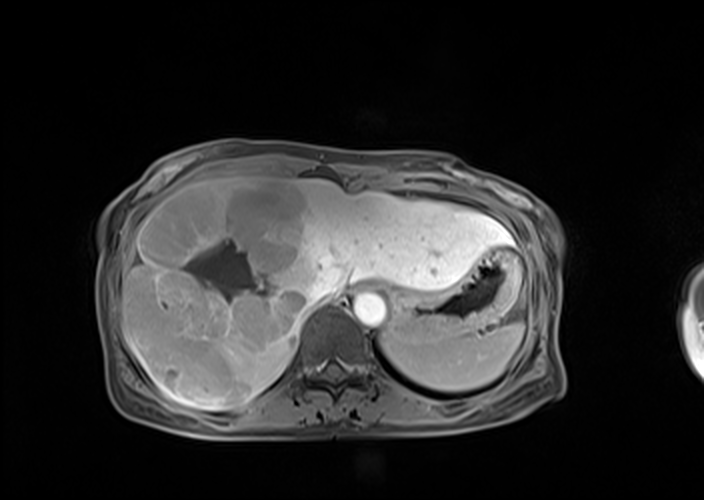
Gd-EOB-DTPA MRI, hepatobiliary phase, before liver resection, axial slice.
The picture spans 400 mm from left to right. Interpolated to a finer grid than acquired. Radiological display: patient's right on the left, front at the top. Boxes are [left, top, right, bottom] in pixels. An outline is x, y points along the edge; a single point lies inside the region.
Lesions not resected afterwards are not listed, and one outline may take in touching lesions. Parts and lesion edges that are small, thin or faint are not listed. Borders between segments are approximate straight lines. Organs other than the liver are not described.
S2 lies at outline 398,200 435,200 471,208 501,224 513,238 513,245 484,251 467,273 441,291 420,291 383,277 364,277 348,283 348,274. S4 occupies outline 316,180 333,184 348,196 383,192 399,198 347,277 342,271. S7 occupies outline 128,260 149,262 301,312 299,343 293,357 275,381 233,409 196,409 164,395 122,335. S8: outline 254,170 265,170 288,180 315,180 347,282 335,295 320,297 302,313 149,261 128,259 150,210 176,188 184,184 187,188 200,178 221,178. The lesion lies at [126, 170, 319, 405], lying in S7 and S8, longest diameter 141 mm here.